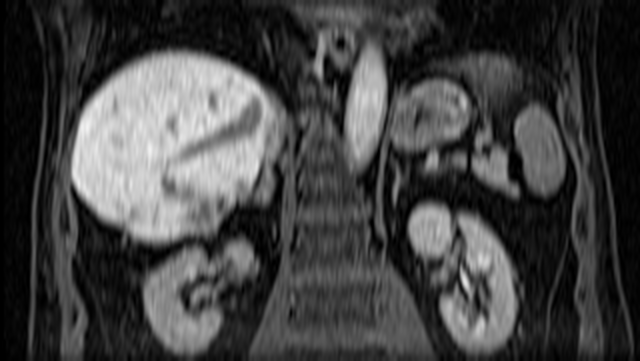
Hepatobiliary-phase MRI of the liver with Gd-EOB-DTPA, coronal reconstruction from the axial series.
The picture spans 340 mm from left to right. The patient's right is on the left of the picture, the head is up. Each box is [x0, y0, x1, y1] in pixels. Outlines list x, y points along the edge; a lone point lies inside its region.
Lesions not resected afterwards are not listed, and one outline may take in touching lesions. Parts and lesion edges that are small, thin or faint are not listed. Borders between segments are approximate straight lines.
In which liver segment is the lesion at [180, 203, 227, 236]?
Segment VI.
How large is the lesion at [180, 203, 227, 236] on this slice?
About 29 mm.
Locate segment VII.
[74, 56, 271, 157].
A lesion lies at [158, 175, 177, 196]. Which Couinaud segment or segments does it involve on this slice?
Segment VI.
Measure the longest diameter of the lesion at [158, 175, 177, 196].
About 14 mm.
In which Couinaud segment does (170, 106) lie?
Segment VII.
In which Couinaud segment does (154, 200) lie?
Segment VI.
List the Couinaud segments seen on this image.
Segments VI and VII.
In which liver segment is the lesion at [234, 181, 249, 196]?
Segment VI.
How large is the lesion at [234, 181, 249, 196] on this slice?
About 11 mm.
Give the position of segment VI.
[72, 158, 259, 242].